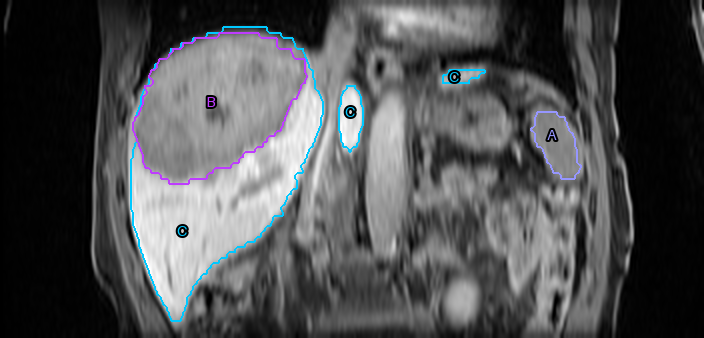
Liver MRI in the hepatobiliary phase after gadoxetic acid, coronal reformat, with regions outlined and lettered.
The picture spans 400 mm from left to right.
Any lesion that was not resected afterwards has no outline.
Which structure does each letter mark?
A: spleen
B: liver lesion (later resected)
C: liver